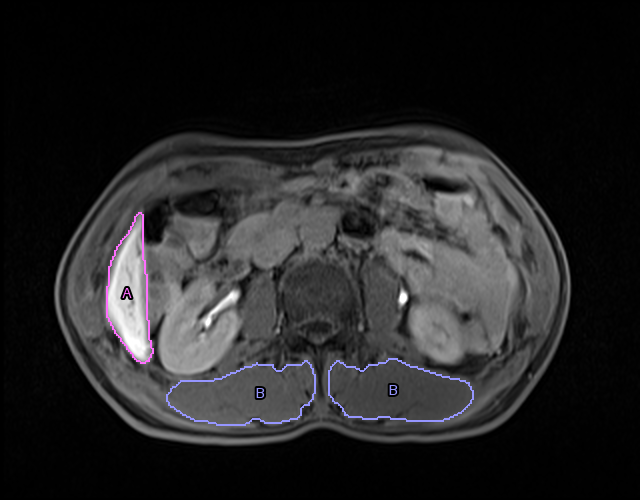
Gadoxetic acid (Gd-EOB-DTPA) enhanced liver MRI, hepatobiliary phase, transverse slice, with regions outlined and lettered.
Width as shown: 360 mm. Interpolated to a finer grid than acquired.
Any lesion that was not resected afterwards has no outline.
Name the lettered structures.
A: liver
B: back muscle group (paraspinal)